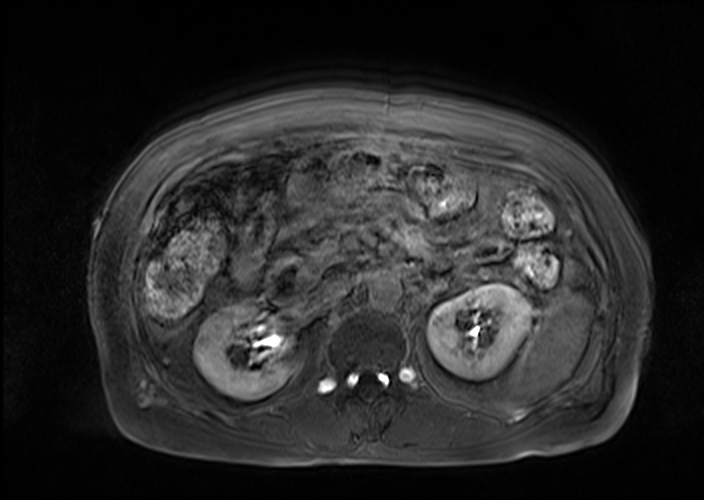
Hepatobiliary-phase MRI of the liver with Gd-EOB-DTPA, axial slice.
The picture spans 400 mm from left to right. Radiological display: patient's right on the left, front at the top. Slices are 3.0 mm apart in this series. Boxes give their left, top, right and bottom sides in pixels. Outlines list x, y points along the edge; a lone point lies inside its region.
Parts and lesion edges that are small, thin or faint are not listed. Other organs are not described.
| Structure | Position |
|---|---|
| spleen | outline (562, 304) (571, 304) (583, 314) (583, 333) (579, 334) (575, 361) (551, 387) (535, 391) (514, 389) (514, 366) (526, 353) (534, 334) |
| right back muscle group (paraspinal) | (302, 421) |
| left back muscle group (paraspinal) | (427, 424) |